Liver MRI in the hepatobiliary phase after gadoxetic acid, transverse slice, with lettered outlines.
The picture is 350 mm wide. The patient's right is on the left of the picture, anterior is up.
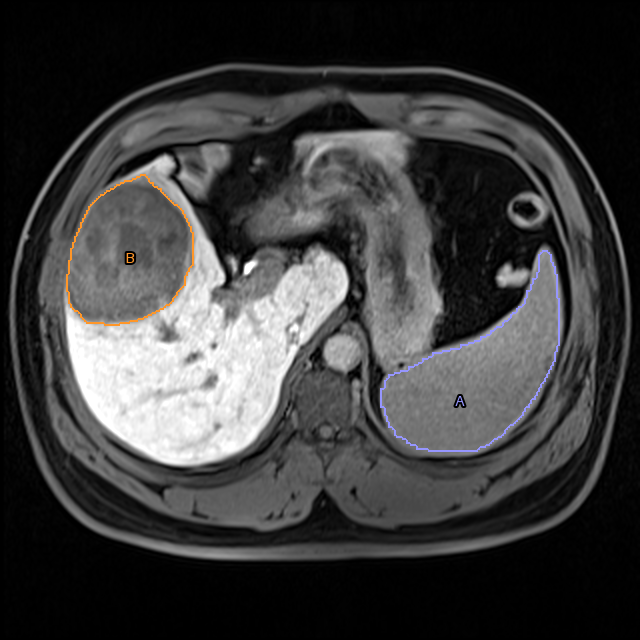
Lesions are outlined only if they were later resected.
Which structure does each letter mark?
A: spleen
B: lesion (later resected)